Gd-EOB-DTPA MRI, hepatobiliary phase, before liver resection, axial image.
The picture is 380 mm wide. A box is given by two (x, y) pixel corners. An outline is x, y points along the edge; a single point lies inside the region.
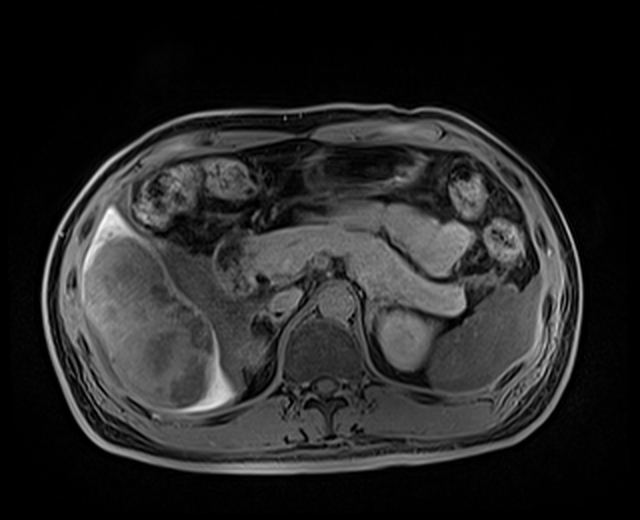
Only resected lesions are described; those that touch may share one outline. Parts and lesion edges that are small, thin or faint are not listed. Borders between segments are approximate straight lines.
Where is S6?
(94, 320)-(231, 411).
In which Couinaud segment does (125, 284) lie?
S5.
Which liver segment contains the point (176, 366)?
S6.
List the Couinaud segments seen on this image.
S5 and S6.
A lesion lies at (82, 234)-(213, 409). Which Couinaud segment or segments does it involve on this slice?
S5 and S6.
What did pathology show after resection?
Hepatocellular carcinoma.